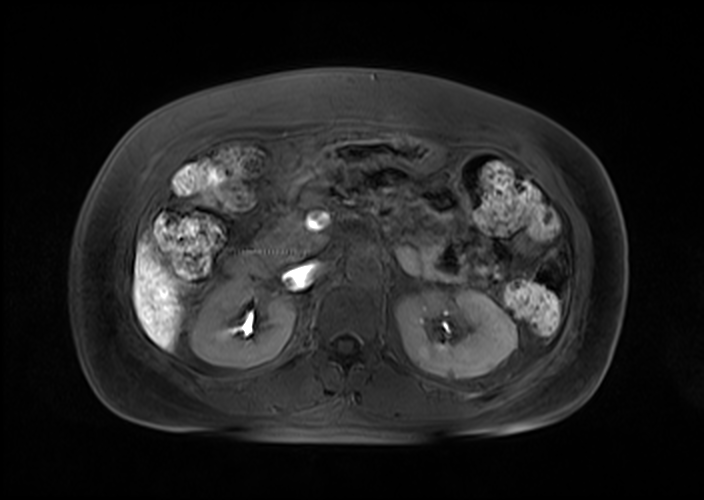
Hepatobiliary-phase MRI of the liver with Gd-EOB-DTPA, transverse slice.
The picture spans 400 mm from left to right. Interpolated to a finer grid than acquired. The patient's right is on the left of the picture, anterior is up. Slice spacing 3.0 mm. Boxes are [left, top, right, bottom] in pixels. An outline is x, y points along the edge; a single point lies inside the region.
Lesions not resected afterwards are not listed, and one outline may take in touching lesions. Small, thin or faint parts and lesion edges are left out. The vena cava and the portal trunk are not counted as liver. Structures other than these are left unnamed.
Located structures:
- Liver: [132, 242, 181, 351]
- Right paraspinal muscle group (erector spinae): (297, 387)
- Left paraspinal muscle group (erector spinae): (389, 394)
No resected lesion lies on this slice.